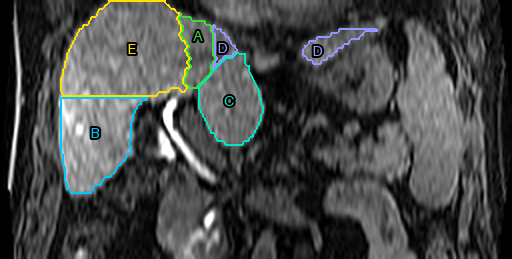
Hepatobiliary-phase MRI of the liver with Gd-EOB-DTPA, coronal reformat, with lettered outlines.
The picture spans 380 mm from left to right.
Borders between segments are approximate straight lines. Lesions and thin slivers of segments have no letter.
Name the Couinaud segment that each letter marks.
A: segment IV (left medial section)
B: segment V (right anterior section, inferior)
C: segment I (caudate lobe)
D: segment II (left lateral section, superior)
E: segment VIII (right anterior section, superior)